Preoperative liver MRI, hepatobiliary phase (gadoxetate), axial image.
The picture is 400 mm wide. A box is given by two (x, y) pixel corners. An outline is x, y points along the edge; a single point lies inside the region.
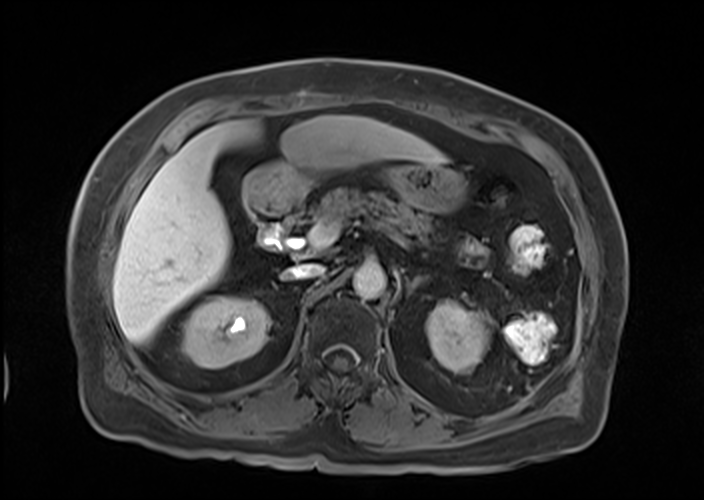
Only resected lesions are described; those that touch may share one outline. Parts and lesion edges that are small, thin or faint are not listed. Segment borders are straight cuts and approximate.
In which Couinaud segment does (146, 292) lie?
S6.
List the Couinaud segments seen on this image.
S3, S4, S5 and S6.
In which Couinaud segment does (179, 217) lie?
S5.